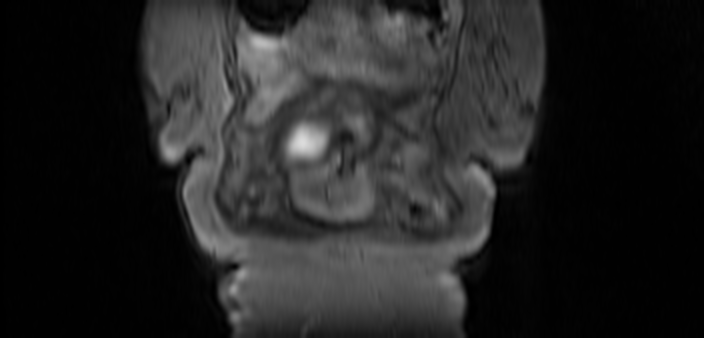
Liver MRI in the hepatobiliary phase after gadoxetic acid, coronal reconstruction from the axial series.
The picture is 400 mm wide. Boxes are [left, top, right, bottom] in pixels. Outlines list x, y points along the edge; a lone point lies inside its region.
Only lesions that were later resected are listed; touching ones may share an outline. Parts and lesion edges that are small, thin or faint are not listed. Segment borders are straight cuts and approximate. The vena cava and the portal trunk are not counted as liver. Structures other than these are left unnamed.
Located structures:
- Liver: outline 303,121 312,121 319,132 327,133 323,138 323,151 317,152 315,157 290,157 284,151 284,143
No lesion that was later resected is cut by this slice.